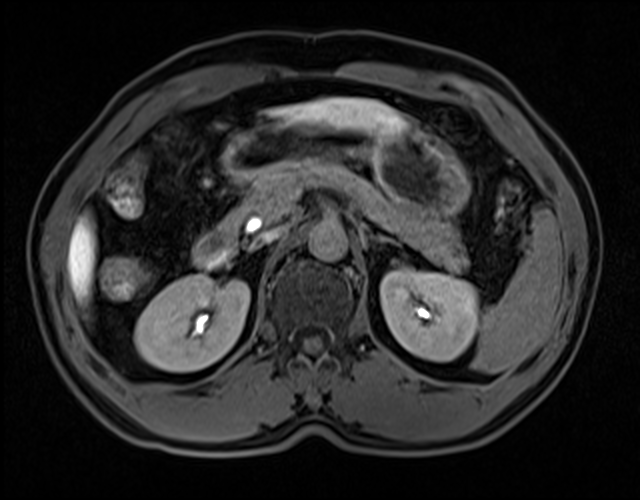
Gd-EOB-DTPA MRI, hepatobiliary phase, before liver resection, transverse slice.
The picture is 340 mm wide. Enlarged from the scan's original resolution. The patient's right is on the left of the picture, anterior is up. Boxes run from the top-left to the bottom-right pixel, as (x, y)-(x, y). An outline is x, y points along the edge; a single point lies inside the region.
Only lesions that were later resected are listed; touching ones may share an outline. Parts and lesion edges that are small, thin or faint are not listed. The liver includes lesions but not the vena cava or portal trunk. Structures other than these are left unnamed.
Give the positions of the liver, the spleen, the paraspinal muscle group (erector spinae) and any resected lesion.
The liver occupies outline (82, 220) (87, 222) (89, 231) (91, 232) (91, 239) (93, 240) (93, 259) (91, 260) (91, 267) (89, 268) (87, 291) (85, 292) (85, 295) (80, 297) (76, 293) (74, 284) (72, 283) (72, 270) (70, 269) (70, 242) (72, 241) (72, 236) (74, 235) (76, 226) and outline (326, 98) (375, 100) (391, 108) (399, 116) (401, 125) (397, 129) (354, 129) (292, 121) (276, 113) (280, 108). The spleen lies at outline (538, 210) (553, 214) (561, 242) (559, 293) (547, 329) (507, 367) (478, 367) (484, 314) (514, 285) (534, 241). The right paraspinal muscle group (erector spinae) lies at outline (256, 366) (267, 366) (272, 380) (285, 380) (292, 370) (305, 370) (309, 387) (293, 396) (291, 417) (275, 427) (262, 421) (253, 435) (241, 439) (208, 441) (162, 431) (138, 401) (144, 396) (181, 396) (199, 402). The left paraspinal muscle group (erector spinae) is seen at outline (354, 362) (383, 362) (403, 376) (410, 386) (423, 388) (426, 396) (481, 396) (489, 405) (479, 419) (447, 433) (421, 437) (374, 433) (357, 419) (344, 421) (334, 411) (334, 392) (320, 391) (326, 370) (353, 380) (350, 366).
No lesion that was later resected is cut by this slice.